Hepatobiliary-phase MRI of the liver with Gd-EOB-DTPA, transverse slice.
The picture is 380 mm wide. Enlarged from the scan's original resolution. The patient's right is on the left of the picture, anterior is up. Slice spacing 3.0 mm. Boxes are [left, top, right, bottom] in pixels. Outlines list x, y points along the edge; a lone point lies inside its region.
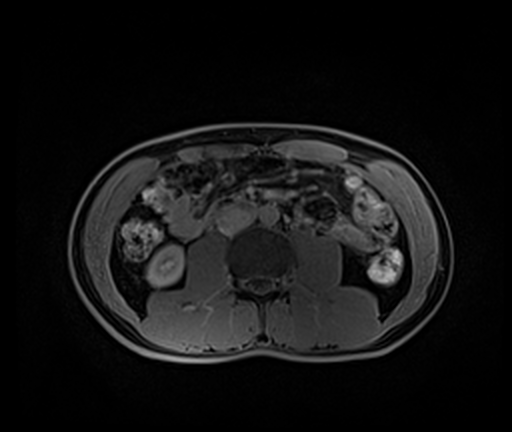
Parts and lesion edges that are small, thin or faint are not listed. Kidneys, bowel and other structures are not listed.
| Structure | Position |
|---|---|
| right paraspinal muscle group (erector spinae) | [142, 296, 257, 351] |
| left paraspinal muscle group (erector spinae) | [266, 286, 379, 349] |